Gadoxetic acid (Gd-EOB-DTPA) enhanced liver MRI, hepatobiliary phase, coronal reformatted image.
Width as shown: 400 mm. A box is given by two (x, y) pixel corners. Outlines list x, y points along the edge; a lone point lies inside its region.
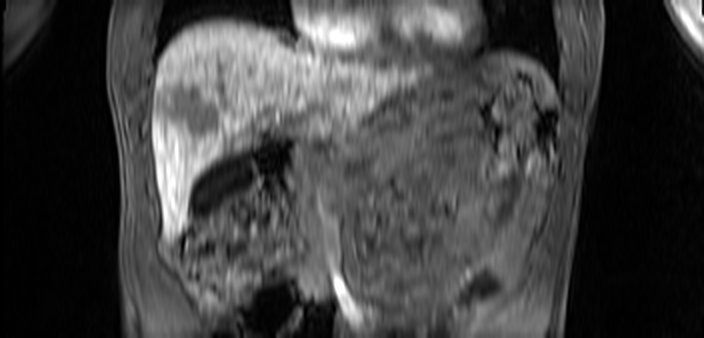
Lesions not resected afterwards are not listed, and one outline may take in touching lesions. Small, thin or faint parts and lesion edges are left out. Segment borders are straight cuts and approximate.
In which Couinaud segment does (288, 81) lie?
S4.
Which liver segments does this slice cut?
S2, S3, S4, S5 and S8.
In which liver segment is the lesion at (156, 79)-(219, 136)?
S8, extending into S5.
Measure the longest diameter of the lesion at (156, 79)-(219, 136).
About 41 mm.